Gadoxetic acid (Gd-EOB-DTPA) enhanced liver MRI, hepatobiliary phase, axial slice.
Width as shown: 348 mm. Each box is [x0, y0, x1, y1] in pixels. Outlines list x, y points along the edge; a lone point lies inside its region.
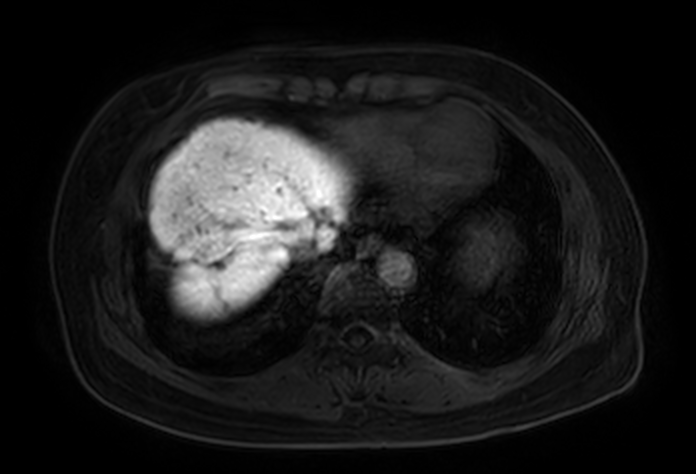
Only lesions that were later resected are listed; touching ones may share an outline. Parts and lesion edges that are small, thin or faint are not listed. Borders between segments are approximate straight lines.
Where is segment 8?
Outline 152,192 291,226 301,230 301,235 285,249 220,251 170,247 152,229.
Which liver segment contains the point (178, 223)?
Segment 8.
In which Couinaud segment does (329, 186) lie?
Segment 2.
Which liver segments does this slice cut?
Segments 1, 2, 4, 7 and 8.
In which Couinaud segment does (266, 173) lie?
Segment 4.